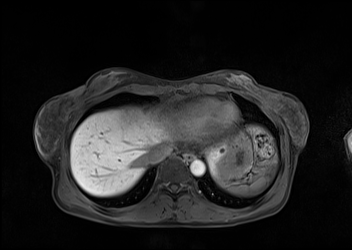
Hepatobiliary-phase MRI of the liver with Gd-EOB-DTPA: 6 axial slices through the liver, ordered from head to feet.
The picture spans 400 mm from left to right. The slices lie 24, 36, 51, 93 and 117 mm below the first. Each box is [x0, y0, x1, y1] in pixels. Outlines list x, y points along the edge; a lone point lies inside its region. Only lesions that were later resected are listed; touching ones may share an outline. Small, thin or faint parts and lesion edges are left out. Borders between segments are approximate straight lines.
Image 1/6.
Cuts segments II, IV, VII and VIII.
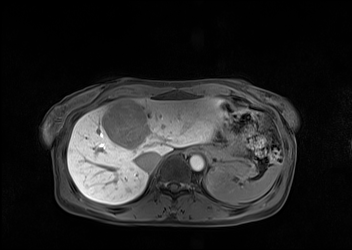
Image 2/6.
Cuts segments I, II, IV, VII and VIII. Lesion at [102, 100, 152, 149], in segment IV, longest diameter 60 mm here, hypointense relative to the liver.
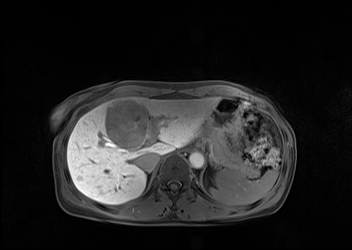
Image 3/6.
Cuts segments I, II, IV, VII and VIII. Lesion at [105, 99, 150, 149], in segment IV, 58 mm across on this slice, hypointense to the surrounding liver.
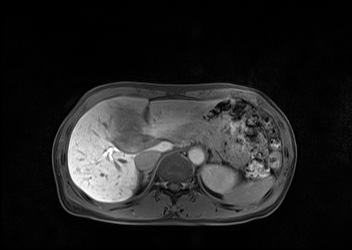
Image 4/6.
Cuts segments I, III, IV, VII and VIII. Lesion at [113, 108, 144, 147], located in segment IV, longest diameter 47 mm here, hypointense relative to the liver.
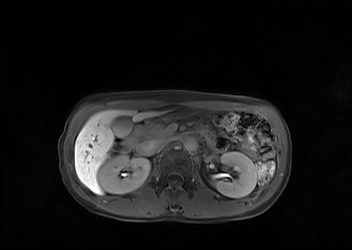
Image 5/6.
Cuts segments III, IV, V and VI.
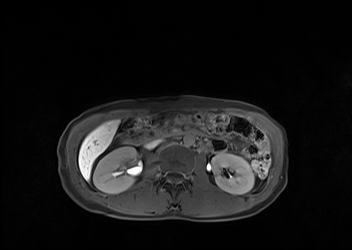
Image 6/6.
Cuts the liver.
Summary: lesion in segment IV, up to 60 mm across; later resected. Histology of the resected specimen: hepatocellular carcinoma.